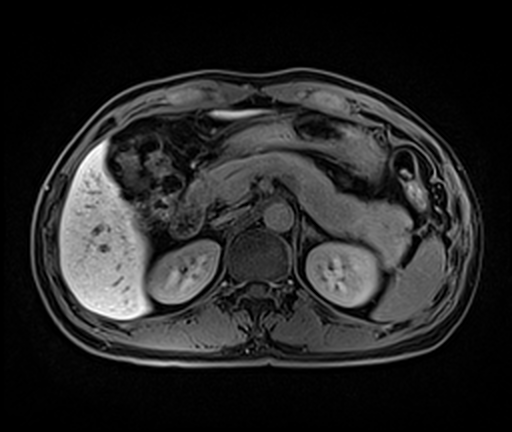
Liver MRI in the hepatobiliary phase after gadoxetic acid, transverse slice.
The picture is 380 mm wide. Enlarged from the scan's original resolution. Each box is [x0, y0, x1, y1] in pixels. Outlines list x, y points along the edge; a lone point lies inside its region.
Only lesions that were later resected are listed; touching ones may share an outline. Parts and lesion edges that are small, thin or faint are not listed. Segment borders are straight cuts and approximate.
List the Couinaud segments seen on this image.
S3, S5 and S6.
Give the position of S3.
Outline 242,110 255,110 255,113 240,115 239,117 220,117 219,115 216,115 216,112 241,112.
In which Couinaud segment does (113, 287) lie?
S6.
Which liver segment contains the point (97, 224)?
S5.